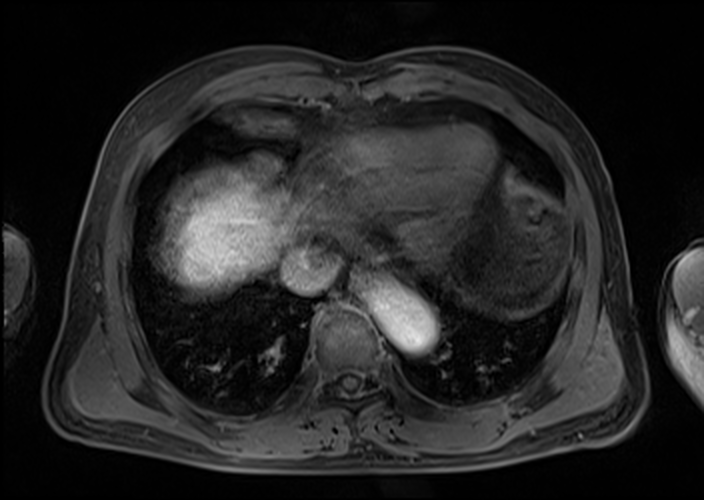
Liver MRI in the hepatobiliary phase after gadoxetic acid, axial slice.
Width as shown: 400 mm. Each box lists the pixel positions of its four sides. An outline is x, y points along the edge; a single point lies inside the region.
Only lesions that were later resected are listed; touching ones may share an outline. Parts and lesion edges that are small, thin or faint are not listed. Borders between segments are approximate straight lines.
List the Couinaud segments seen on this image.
Segments IV and VIII.
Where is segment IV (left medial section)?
Outline (232, 182) (249, 184) (273, 206) (281, 226) (281, 235) (275, 243) (192, 217) (200, 202).
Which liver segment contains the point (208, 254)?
Segment VIII (right anterior section, superior).
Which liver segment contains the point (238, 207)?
Segment IV (left medial section).